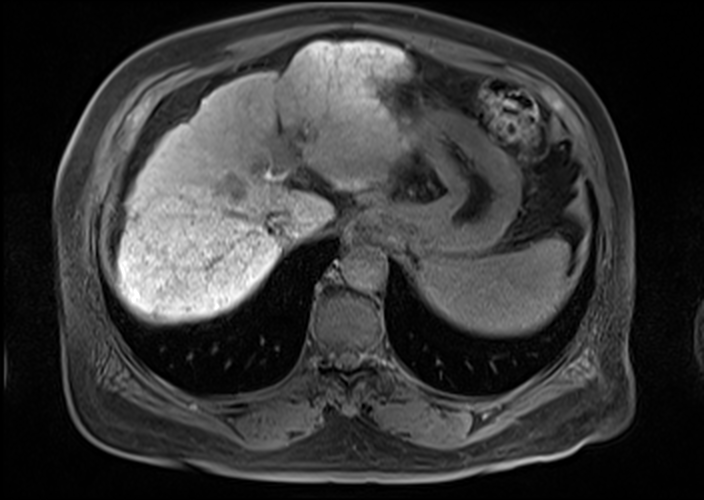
Gd-EOB-DTPA MRI, hepatobiliary phase, before liver resection, transverse slice.
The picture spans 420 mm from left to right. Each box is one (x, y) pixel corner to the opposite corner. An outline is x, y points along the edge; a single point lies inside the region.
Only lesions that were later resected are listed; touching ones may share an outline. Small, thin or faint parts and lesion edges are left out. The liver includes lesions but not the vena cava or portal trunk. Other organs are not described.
Liver: (118, 38) to (411, 321). The spleen lies at (422, 238) to (567, 331).
No resected lesion lies on this slice.